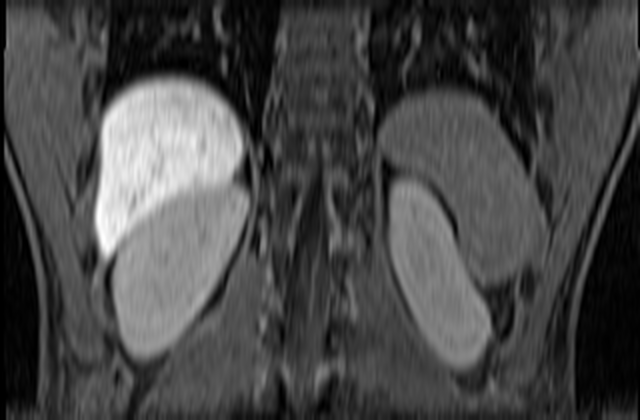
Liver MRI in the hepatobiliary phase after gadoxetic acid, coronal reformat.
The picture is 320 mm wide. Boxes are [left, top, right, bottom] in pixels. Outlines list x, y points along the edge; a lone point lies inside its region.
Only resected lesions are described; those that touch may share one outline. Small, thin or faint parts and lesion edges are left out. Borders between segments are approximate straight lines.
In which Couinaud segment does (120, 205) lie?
Segment VI.
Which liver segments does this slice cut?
Segments VI and VII.
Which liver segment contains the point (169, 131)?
Segment VII.